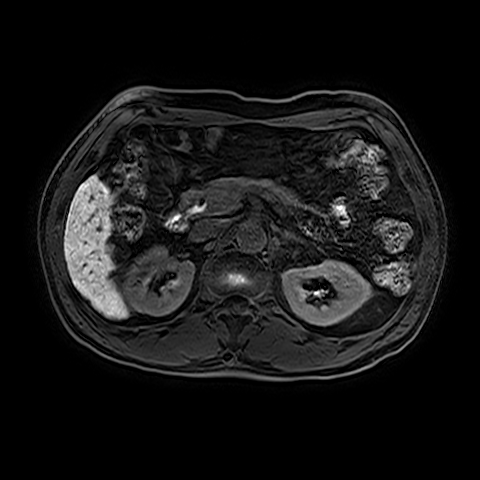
Liver MRI in the hepatobiliary phase after gadoxetic acid, transverse slice.
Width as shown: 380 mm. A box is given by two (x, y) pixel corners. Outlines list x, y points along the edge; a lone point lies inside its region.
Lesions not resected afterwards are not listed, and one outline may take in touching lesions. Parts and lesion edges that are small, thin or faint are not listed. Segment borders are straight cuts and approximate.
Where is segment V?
Outline (91, 176) (98, 179) (110, 198) (109, 229) (105, 239) (109, 258) (67, 261) (64, 238) (70, 206) (78, 188).
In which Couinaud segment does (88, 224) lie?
Segment V.
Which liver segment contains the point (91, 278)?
Segment VI.
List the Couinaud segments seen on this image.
Segments V and VI.